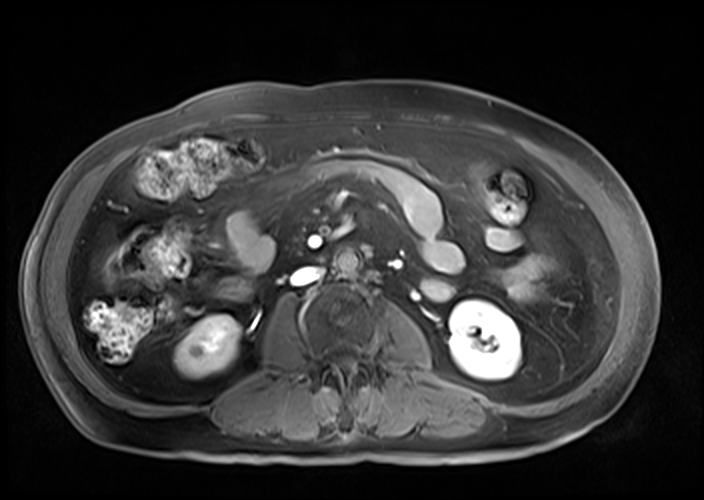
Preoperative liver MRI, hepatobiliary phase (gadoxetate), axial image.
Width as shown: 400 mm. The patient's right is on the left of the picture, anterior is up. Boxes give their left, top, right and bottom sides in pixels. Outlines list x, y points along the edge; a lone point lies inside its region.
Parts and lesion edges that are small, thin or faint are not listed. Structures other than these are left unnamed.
Right paraspinal muscle group: left=212, top=380, right=337, bottom=437. Left paraspinal muscle group: left=356, top=376, right=483, bottom=437.